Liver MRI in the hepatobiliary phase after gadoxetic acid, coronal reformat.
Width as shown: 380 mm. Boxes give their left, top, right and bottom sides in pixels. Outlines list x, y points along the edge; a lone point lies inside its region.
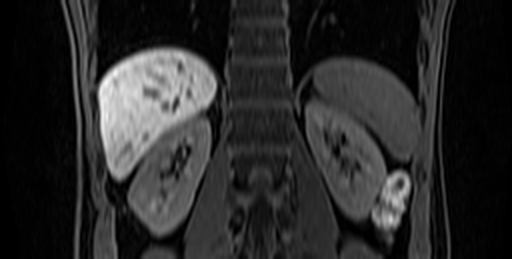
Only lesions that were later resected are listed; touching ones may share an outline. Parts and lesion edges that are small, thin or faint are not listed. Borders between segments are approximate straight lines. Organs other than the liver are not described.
Anatomy and findings:
- S6: left=100, top=93, right=213, bottom=177
- S7: left=100, top=49, right=215, bottom=92
No resected lesion lies on this slice.